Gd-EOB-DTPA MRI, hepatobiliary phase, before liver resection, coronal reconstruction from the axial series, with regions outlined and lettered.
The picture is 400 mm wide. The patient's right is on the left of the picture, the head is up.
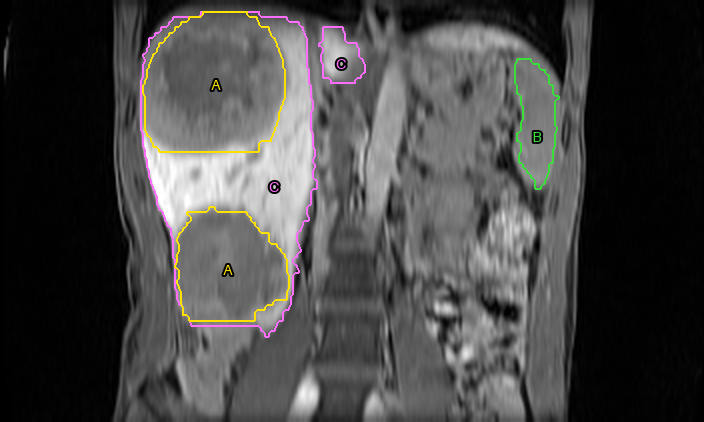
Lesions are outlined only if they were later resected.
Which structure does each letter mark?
A: lesion (later resected)
B: spleen
C: liver